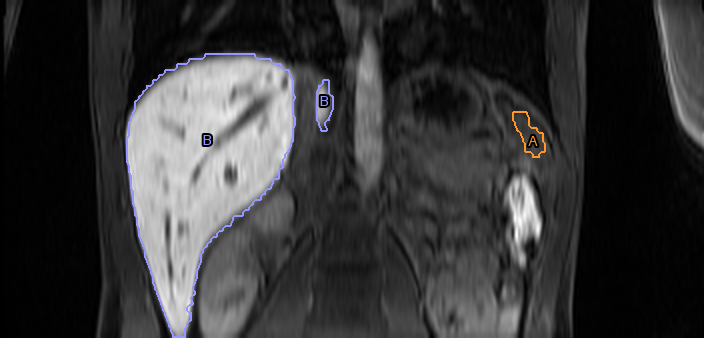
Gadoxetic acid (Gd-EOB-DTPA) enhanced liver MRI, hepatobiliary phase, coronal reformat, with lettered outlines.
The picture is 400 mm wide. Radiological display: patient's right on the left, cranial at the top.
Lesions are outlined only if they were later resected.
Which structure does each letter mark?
A: spleen
B: liver